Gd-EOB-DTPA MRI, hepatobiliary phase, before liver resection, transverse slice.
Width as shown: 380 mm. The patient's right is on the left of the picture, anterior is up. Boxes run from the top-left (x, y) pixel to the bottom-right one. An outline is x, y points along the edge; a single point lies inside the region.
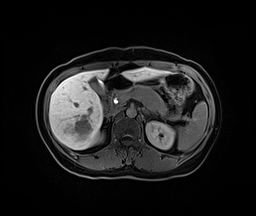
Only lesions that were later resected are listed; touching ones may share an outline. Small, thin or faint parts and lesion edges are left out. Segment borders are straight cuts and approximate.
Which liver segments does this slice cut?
Segments 3, 4, 5 and 6.
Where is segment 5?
Outline 83,72 88,72 91,76 87,81 87,83 95,92 99,99 99,102 101,105 101,112 50,108 51,96 57,87 64,80.
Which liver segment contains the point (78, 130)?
Segment 6.
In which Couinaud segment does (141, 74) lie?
Segment 3.
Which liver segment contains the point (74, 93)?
Segment 5.
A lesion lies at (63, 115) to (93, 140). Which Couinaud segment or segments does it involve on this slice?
Segment 6.
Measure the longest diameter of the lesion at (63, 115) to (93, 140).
About 47 mm.